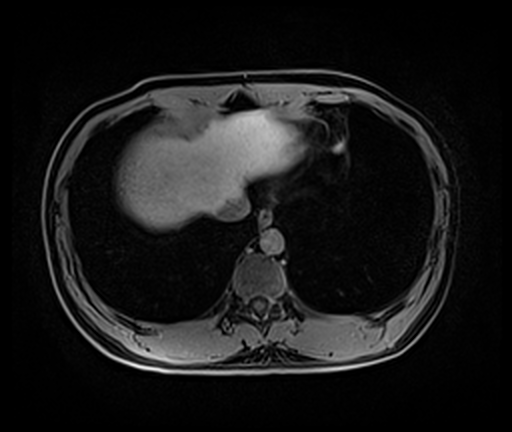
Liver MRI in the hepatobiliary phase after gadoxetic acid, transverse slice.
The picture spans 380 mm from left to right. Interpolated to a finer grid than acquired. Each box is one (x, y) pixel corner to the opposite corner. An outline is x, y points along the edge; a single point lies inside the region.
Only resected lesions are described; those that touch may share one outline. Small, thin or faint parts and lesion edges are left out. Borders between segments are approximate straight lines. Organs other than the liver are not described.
Segment II lies at outline 254,110 269,112 272,118 289,128 295,134 299,153 289,165 277,171 246,179 240,189 232,135 232,116. Segment IV: outline 226,118 231,118 239,193 225,201 187,171 152,153 138,141 146,134 191,138 203,132 212,122. Segment VII occupies outline 142,218 185,218 185,219 183,221 180,221 179,223 176,223 175,225 168,225 167,227 156,227 155,225 150,225 149,223 146,223. Segment VIII: outline 136,142 152,154 187,172 219,196 223,203 215,211 198,211 189,217 134,215 126,207 122,197 120,170 128,150.
This slice passes through no resected lesion.